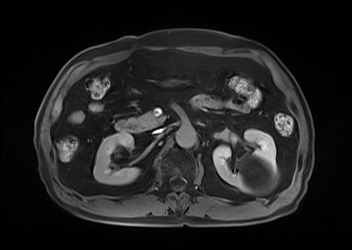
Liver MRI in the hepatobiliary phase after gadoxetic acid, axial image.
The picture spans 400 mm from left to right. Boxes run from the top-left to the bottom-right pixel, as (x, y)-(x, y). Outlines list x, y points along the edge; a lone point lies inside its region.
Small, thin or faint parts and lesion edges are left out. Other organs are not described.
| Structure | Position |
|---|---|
| right paraspinal muscle group (erector spinae) | outline (140, 198) (156, 198) (162, 204) (166, 199) (171, 199) (175, 202) (175, 209) (172, 210) (168, 207) (167, 216) (155, 216) (150, 211) (145, 216) (123, 216) (101, 212) (92, 204) (93, 202) (123, 204) |
| left paraspinal muscle group (erector spinae) | outline (185, 196) (189, 197) (194, 205) (197, 203) (198, 198) (202, 198) (238, 207) (262, 203) (266, 209) (263, 213) (252, 216) (217, 218) (209, 217) (205, 213) (202, 217) (191, 217) (186, 213) (190, 208) (182, 208) (182, 200) |